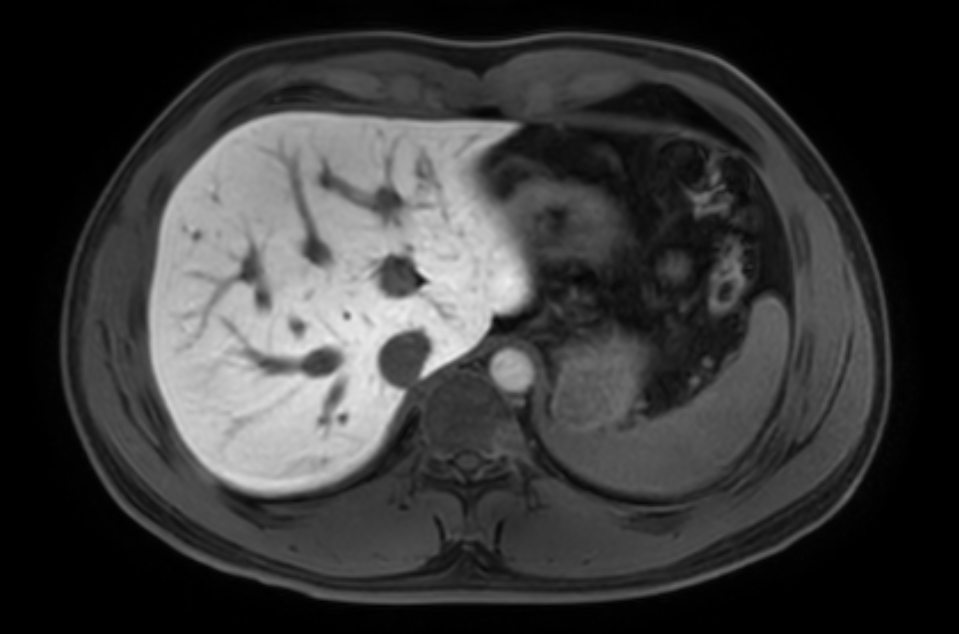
Liver MRI in the hepatobiliary phase after gadoxetic acid, axial image.
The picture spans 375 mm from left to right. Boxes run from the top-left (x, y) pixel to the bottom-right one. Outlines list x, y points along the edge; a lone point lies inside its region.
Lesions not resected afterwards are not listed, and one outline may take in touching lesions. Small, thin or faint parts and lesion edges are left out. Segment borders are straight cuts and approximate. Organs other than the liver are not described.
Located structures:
- S1: (452, 327)
- S3: (461, 244)
- S4: (321, 174)
- S7: (273, 427)
- S8: (232, 284)
No lesion that was later resected is cut by this slice.